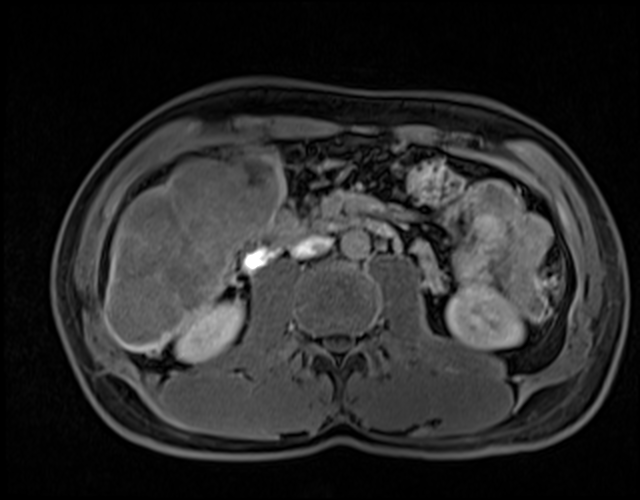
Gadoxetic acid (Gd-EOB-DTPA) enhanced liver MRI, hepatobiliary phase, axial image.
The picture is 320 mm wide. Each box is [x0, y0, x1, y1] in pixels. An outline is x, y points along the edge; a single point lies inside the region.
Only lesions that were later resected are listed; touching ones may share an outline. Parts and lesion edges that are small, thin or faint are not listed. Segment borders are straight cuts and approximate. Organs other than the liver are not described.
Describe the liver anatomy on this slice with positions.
S5 is seen at (184, 234). S6 is seen at (143, 317). Liver lesion: [106, 154, 281, 347], lying in S5, extending into S6, measuring 116 mm on this slice, darker than the surrounding parenchyma.